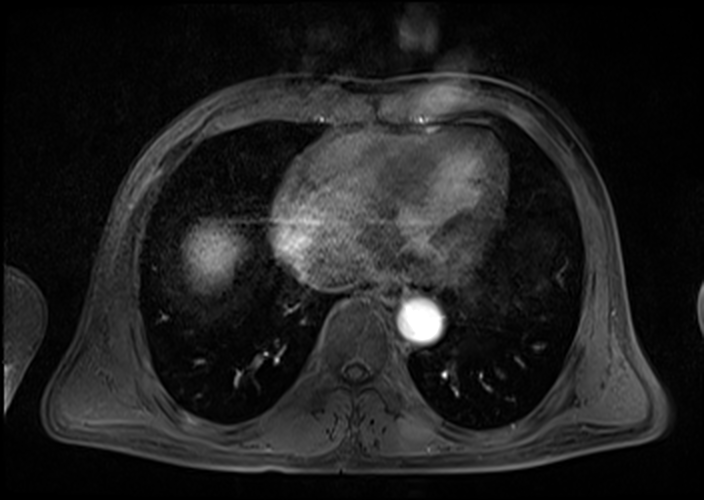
Gadoxetic acid (Gd-EOB-DTPA) enhanced liver MRI, hepatobiliary phase, transverse slice.
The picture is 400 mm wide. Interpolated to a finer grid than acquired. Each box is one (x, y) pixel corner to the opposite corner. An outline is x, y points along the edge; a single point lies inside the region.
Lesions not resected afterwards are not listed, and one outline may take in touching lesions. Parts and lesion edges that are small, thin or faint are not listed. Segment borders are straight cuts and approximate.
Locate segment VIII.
Outline 198,220 221,220 239,232 247,244 247,253 233,270 231,281 209,293 200,293 188,283 182,263 182,244.
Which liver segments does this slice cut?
Segment VIII.
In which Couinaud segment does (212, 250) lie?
Segment VIII.